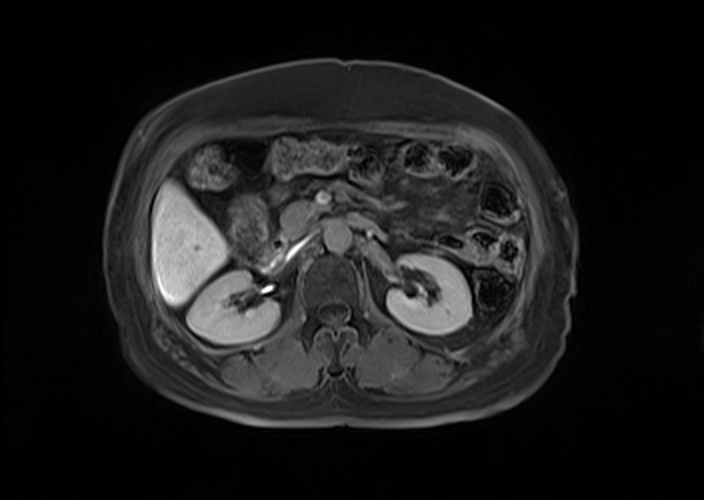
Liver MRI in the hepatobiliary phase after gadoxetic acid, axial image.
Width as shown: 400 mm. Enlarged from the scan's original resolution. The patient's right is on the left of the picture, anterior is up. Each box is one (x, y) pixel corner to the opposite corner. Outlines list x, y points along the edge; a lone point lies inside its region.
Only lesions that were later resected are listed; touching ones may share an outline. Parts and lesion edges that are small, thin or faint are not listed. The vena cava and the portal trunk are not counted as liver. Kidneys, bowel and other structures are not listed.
{"liver": "outline 168,178 185,188 227,244 227,261 179,305 168,305 152,279 154,202", "right back muscle group (paraspinal)": "outline 286,338 301,340 308,354 312,342 331,352 329,365 317,372 313,387 294,389 291,393 254,395 228,379 226,362 230,358 247,356 255,360 272,344", "left back muscle group (paraspinal)": "outline 384,332 407,340 420,354 445,358 451,366 451,379 437,389 417,393 364,385 358,377 358,368 346,363 344,348 352,338 360,346 373,346"}
No lesion that was later resected is cut by this slice.